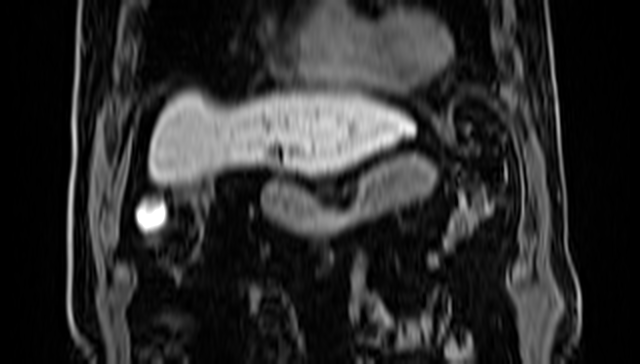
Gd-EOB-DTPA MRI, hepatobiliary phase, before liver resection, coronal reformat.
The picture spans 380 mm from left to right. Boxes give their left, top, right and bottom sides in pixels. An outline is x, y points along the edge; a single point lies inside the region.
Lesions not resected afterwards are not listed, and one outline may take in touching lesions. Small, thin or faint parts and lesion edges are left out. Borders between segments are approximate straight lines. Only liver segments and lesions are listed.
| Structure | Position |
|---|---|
| S2 | outline (284, 91) (291, 96) (380, 96) (383, 101) (392, 101) (401, 111) (409, 112) (417, 122) (415, 135) (412, 141) (287, 141) (286, 137) (292, 135) (292, 107) |
| S3 | outline (285, 141) (399, 142) (399, 145) (392, 151) (373, 156) (370, 161) (361, 161) (344, 176) (297, 176) (297, 182) (306, 182) (307, 185) (265, 186) (265, 182) (274, 180) (278, 155) (274, 150) (276, 142) |
| S4 | outline (181, 86) (194, 86) (217, 106) (246, 106) (269, 91) (283, 91) (291, 107) (291, 135) (275, 142) (275, 165) (263, 166) (260, 171) (199, 176) (196, 181) (174, 181) (172, 176) (165, 176) (164, 107) |
| S5 | outline (148, 167) (163, 167) (163, 175) (172, 177) (173, 181) (169, 181) (166, 186) (159, 186) (156, 181) (150, 180) |
| S8 | outline (162, 107) (163, 107) (163, 166) (148, 166) (148, 142) (150, 140) (150, 137) (152, 135) (152, 132) (156, 125) (156, 122) |
No resected lesion lies on this slice.